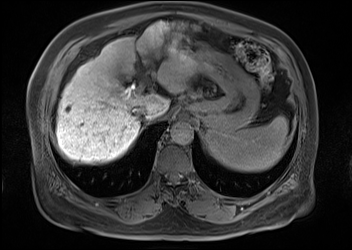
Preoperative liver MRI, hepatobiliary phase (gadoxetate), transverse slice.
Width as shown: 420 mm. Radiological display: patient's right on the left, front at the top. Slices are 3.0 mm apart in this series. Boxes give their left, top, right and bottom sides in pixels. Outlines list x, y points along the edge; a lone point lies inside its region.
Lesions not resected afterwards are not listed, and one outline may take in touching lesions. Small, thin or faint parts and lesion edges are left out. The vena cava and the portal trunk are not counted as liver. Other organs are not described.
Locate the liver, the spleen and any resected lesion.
The liver is seen at left=56, top=36, right=169, bottom=163 and left=136, top=20, right=199, bottom=93. Spleen: left=208, top=117, right=286, bottom=170.